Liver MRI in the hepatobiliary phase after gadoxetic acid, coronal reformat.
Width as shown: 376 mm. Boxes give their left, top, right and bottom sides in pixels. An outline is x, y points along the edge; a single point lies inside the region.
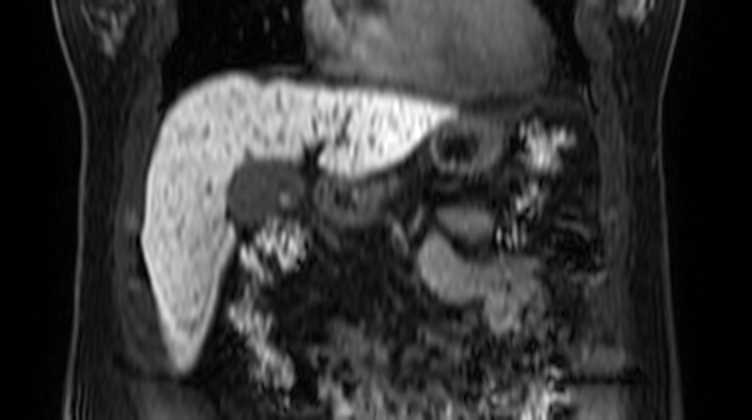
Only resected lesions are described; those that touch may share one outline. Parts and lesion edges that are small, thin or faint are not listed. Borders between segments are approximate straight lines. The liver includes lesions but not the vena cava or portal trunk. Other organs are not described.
{"liver": "outline (219, 76) (248, 76) (259, 84) (288, 80) (305, 88) (386, 88) (450, 104) (455, 114) (431, 127) (400, 159) (362, 179) (335, 175) (320, 166) (326, 139) (309, 143) (292, 163) (284, 159) (237, 163) (225, 189) (225, 218) (235, 233) (231, 254) (219, 269) (207, 326) (191, 358) (179, 363) (142, 246) (148, 173) (168, 113) (187, 92)"}
This slice passes through no resected lesion.